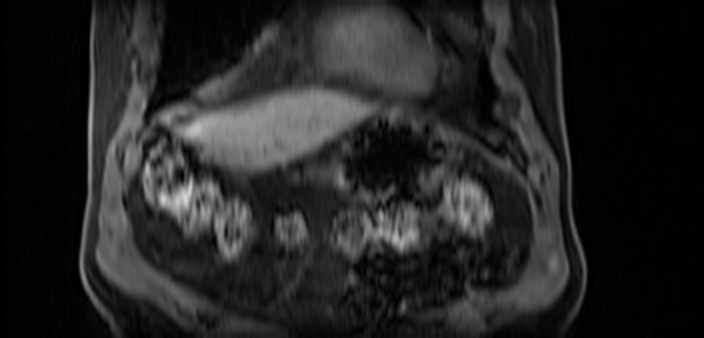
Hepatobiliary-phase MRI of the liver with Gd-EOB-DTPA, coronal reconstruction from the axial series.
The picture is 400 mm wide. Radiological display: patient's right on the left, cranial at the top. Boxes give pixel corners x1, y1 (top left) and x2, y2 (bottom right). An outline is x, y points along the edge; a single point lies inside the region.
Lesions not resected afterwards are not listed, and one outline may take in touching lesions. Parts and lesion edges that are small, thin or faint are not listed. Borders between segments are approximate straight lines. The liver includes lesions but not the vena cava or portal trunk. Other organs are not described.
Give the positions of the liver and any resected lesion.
The liver is seen at outline 275,95 340,95 343,100 358,100 361,109 371,114 328,142 320,142 305,157 293,157 276,168 243,168 240,173 229,173 214,157 204,157 184,136 172,135 175,127 195,121 199,111 226,111 230,116 252,106 255,100 272,100.
This slice passes through no resected lesion.